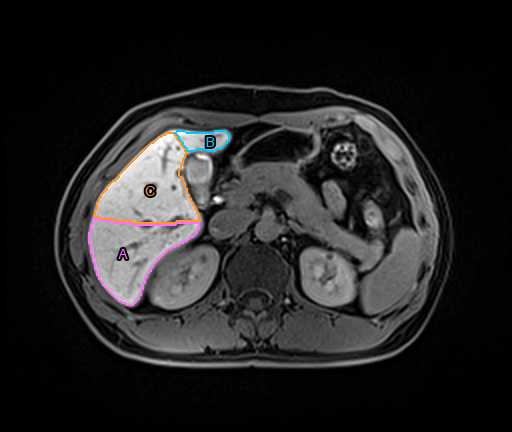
Gd-EOB-DTPA MRI, hepatobiliary phase, before liver resection, transverse slice, with regions outlined and lettered.
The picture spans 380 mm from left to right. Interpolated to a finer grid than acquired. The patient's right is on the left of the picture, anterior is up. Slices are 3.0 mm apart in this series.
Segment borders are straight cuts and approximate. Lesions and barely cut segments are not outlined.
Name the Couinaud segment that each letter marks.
A: segment VI (right posterior section, inferior)
B: segment IV (left medial section)
C: segment V (right anterior section, inferior)